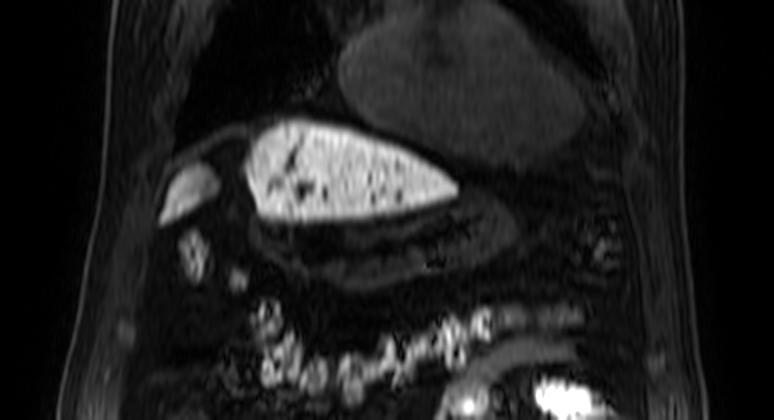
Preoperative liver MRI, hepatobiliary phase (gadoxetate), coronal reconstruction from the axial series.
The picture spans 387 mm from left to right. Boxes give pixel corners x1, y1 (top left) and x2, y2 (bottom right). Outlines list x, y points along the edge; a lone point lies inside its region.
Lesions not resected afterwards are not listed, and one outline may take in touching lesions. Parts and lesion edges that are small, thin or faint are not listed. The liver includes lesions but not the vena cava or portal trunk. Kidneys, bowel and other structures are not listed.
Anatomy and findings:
- Liver: outline 195,172 208,172 218,180 221,185 219,194 209,195 192,211 169,223 174,201 184,181 and outline 275,116 318,116 329,124 356,124 363,132 408,148 417,153 423,164 451,181 451,190 445,193 451,198 429,199 419,206 415,203 366,219 265,219 258,210 246,161 256,129